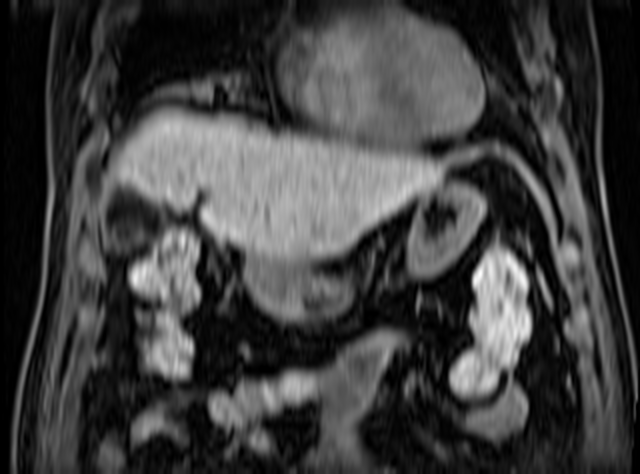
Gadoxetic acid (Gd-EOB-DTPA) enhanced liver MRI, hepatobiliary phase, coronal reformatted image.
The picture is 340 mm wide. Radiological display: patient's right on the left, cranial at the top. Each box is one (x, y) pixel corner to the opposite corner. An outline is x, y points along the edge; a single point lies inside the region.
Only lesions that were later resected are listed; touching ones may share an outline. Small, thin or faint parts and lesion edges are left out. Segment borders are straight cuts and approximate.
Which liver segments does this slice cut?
S2, S3 and S4.
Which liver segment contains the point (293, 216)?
S3.
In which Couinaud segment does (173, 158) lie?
S4.
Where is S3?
Outline 239,171 443,171 443,176 436,190 409,196 406,210 365,229 340,262 275,262 272,256 249,256 222,236 207,236 200,222 203,197 222,191.
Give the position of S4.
Outline 159,112 240,119 249,132 267,137 222,190 210,196 199,190 194,203 177,210 114,176 128,139.